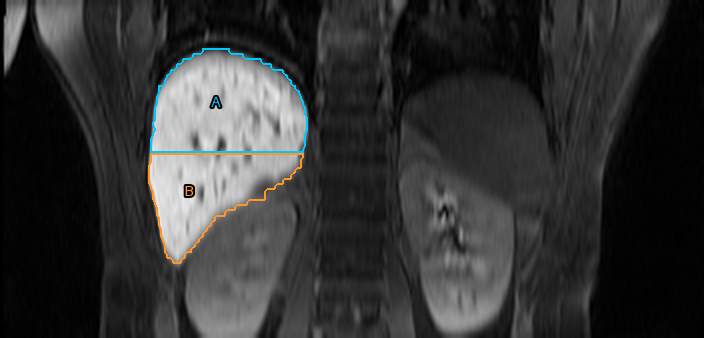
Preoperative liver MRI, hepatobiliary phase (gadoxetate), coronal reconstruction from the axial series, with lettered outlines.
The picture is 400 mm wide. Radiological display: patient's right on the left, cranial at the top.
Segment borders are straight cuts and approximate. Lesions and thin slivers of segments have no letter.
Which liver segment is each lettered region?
A: Couinaud segment VII
B: Couinaud segment VI